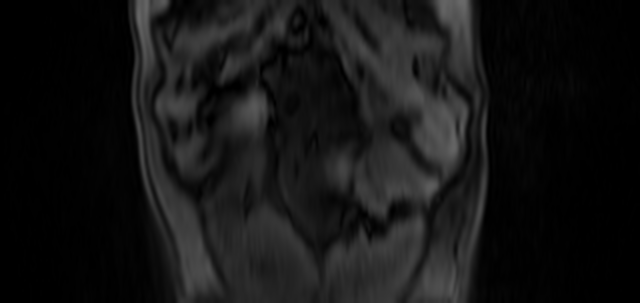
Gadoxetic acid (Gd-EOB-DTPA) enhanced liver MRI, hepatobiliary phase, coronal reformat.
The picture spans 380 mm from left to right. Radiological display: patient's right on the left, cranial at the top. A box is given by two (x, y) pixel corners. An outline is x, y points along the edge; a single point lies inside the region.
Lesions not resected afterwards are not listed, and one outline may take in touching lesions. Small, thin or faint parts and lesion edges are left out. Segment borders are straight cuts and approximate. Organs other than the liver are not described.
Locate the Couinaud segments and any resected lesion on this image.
Segment IV lies at (251, 109).